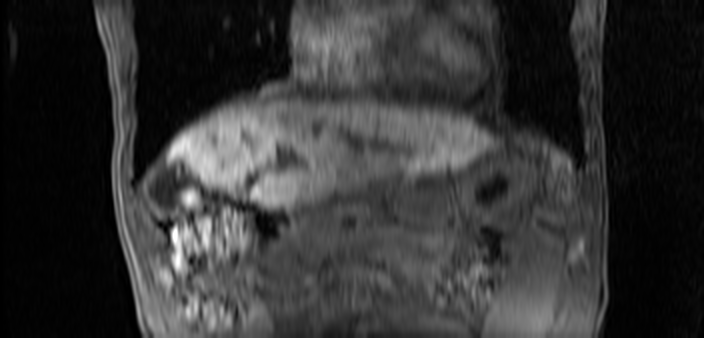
Preoperative liver MRI, hepatobiliary phase (gadoxetate), coronal reformat.
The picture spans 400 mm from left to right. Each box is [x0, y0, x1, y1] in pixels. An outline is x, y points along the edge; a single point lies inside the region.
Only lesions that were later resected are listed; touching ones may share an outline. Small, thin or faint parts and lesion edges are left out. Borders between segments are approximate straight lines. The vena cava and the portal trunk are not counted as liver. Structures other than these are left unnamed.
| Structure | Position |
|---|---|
| liver | outline 275,100 296,100 299,106 328,100 331,106 464,111 468,121 482,121 499,141 471,157 468,168 395,173 368,189 339,189 316,205 259,205 244,194 210,194 208,184 194,183 198,175 184,163 166,162 172,138 187,121 201,121 209,111 227,106 272,106 |
| spleen | outline 521,243 561,244 559,294 555,297 561,304 551,320 543,323 547,328 545,337 482,337 496,291 507,290 510,276 518,273 518,254 514,249 |